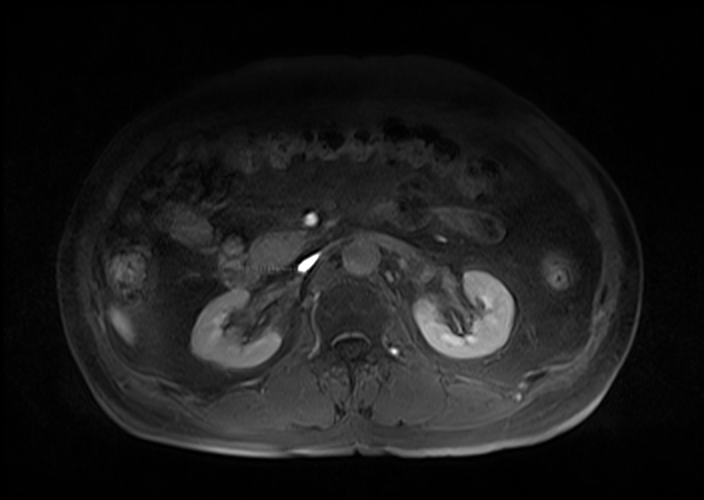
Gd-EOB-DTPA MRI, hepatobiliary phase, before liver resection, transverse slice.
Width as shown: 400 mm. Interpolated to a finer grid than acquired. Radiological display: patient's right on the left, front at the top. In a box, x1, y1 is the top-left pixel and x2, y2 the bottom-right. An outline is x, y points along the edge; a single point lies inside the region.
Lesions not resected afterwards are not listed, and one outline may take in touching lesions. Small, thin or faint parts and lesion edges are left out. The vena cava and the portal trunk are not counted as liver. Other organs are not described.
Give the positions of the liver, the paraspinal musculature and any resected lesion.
The liver occupies x1=108 y1=304 x2=135 y2=343. Right paraspinal musculature: (296, 398). The left paraspinal musculature is seen at x1=358 y1=362 x2=501 y2=429.